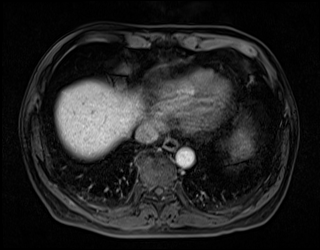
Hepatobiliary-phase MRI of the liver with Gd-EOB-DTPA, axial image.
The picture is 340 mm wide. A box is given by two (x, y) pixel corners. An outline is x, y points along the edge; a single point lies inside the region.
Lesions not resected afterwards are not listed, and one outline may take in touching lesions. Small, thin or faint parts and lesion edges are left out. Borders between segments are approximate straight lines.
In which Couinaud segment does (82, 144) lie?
Segment VII.
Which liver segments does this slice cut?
Segments IV, VII and VIII.